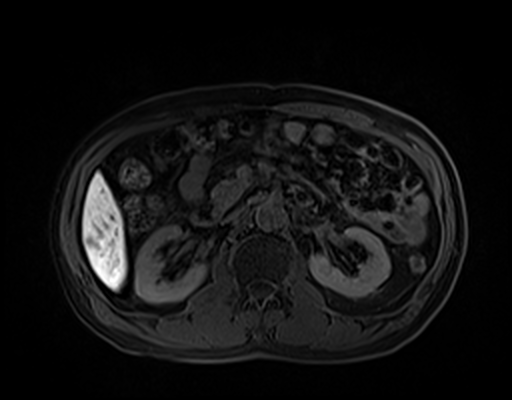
Gd-EOB-DTPA MRI, hepatobiliary phase, before liver resection, axial image.
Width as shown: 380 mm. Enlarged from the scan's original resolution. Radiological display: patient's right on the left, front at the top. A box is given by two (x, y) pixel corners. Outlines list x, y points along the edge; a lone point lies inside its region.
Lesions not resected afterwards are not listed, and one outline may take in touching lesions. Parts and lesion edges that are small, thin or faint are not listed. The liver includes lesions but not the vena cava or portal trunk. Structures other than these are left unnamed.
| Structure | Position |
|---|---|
| liver | (84, 174)-(125, 287) |
| right back muscle group (paraspinal) | (158, 304)-(253, 345) |
| left back muscle group (paraspinal) | (262, 302)-(361, 347) |
| focal liver lesion | (86, 232)-(103, 251); measuring 15 mm on this slice; hypointense to the surrounding liver |